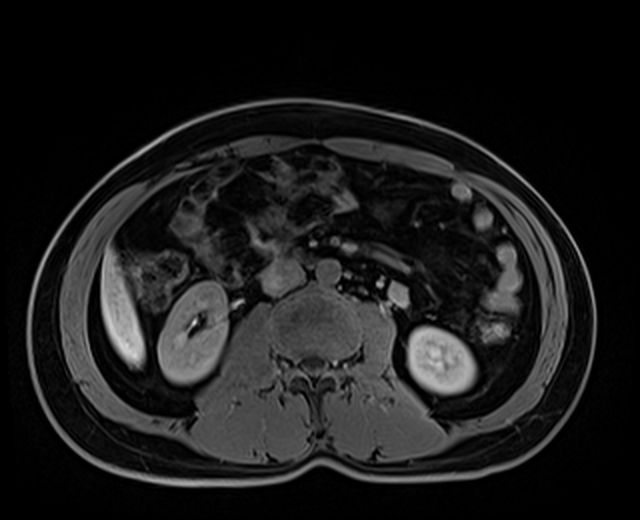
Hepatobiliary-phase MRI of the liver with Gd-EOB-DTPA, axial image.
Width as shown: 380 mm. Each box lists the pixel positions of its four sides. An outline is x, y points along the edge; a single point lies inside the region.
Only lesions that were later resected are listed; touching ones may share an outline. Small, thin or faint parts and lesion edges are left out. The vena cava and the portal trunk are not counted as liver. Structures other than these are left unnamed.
{"liver": "left=102, top=254, right=143, bottom=363", "right back muscle group (paraspinal)": "left=192, top=390, right=309, bottom=461", "left back muscle group (paraspinal)": "left=324, top=384, right=445, bottom=461"}
No resected lesion lies on this slice.